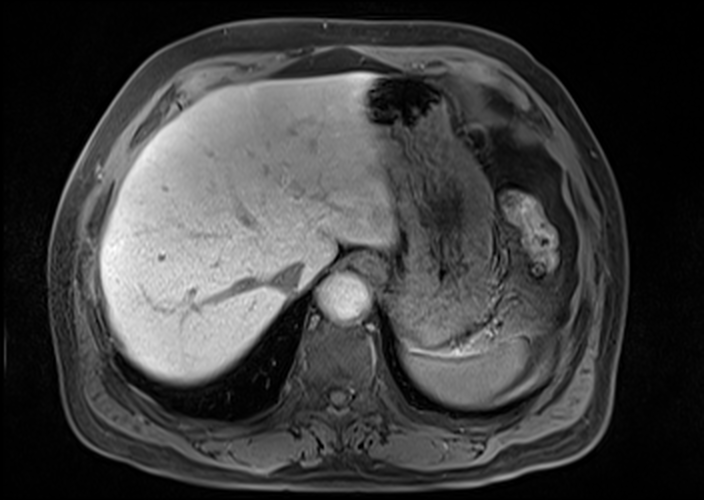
Gd-EOB-DTPA MRI, hepatobiliary phase, before liver resection, transverse slice.
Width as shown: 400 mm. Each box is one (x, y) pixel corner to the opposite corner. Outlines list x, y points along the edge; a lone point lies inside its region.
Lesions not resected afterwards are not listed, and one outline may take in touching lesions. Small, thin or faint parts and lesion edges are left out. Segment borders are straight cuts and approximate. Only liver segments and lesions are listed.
Segment I (caudate lobe) is seen at outline 306,230 313,230 333,240 337,244 337,253 305,284 305,289 298,289 302,266 290,261 290,252 296,238. Segment II (left lateral section, superior) occupies outline 354,72 371,76 363,94 363,105 365,117 375,130 381,175 389,196 393,237 387,245 334,241 308,229 258,85 258,82. Segment IV (left medial section) occupies outline 256,82 307,226 295,238 291,251 156,135 204,96 228,86 247,86. Segment VII (right posterior section, superior) is seen at outline 268,276 271,277 267,285 283,296 277,313 235,359 199,379 168,379 148,371 128,355 112,325 118,320. Segment VIII (right anterior section, superior) lies at outline 154,136 283,246 289,252 291,263 277,273 255,281 112,321 102,281 104,236 124,180.